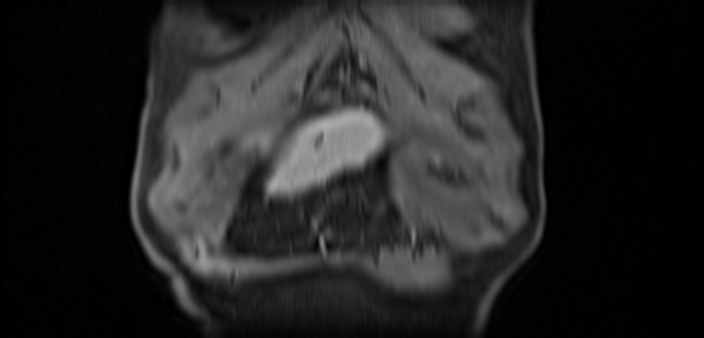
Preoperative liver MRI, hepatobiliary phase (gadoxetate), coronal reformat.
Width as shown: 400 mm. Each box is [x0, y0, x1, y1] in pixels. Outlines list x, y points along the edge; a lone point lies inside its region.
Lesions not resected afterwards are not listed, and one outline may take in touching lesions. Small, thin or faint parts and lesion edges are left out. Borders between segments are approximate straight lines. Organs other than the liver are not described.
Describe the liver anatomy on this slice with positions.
Segment II (left lateral section, superior) occupies outline 331,106 362,106 365,111 372,111 373,115 324,115. Segment III (left lateral section, inferior) is seen at outline 309,116 380,116 379,125 387,128 387,141 366,163 343,163 339,172 322,184 291,189 289,194 266,194 264,180 278,167 276,159 282,154 237,152 242,138 247,132 294,127.